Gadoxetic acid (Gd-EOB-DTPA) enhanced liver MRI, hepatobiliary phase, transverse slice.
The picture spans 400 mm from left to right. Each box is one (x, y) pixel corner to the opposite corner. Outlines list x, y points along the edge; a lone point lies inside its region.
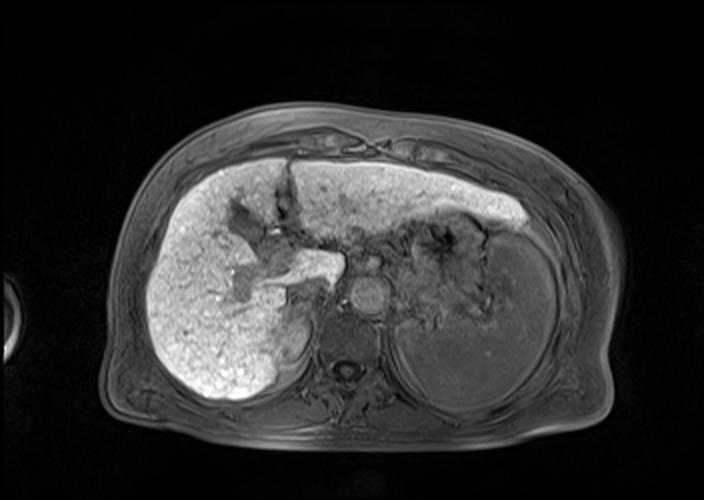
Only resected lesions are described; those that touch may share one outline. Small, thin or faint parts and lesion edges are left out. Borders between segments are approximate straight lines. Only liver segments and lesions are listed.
Segment 1 occupies (286, 248) to (345, 285). Segment 3: (292, 160) to (527, 239). Segment 4 lies at outline 246,160 285,160 287,175 277,194 279,215 275,219 250,213 239,203 231,213 226,213 192,191 198,184. Segment 5 lies at outline 190,192 227,214 227,225 253,248 257,261 240,267 233,274 233,291 229,293 146,307 148,278 160,244 164,243 170,216 178,202. Segment 6 occupies (146, 282) to (287, 399).